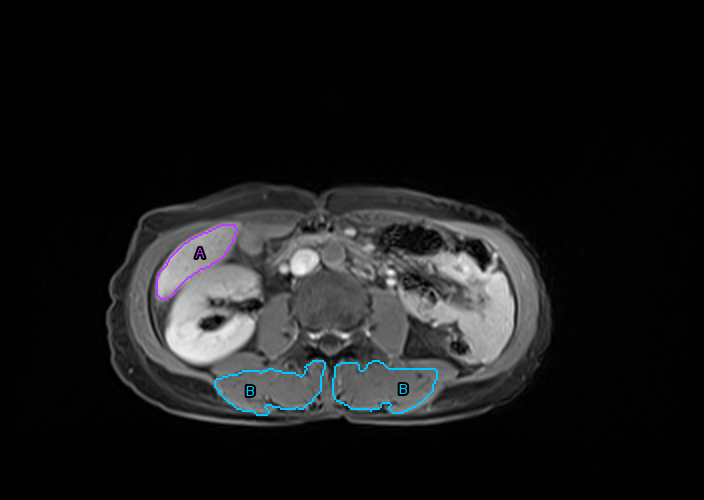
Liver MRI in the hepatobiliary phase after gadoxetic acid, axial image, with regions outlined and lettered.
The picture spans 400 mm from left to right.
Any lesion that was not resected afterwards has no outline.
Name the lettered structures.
A: liver
B: paraspinal muscle group